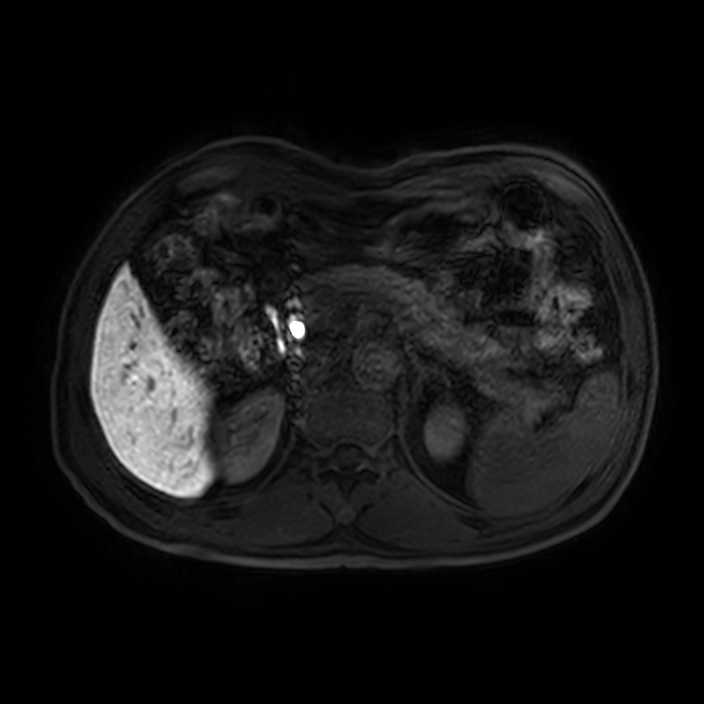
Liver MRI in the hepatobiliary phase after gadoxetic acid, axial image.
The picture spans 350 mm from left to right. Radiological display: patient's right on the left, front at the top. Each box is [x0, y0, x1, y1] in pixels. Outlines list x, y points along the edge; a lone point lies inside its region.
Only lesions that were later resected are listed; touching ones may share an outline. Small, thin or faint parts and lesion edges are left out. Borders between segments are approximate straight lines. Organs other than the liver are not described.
{"segment V": "outline 124,260 155,319 203,379 94,401 92,360 96,338 108,292", "segment VI": "outline 200,380 209,386 201,406 201,443 211,477 195,495 174,495 140,479 120,461 108,443 94,402"}
No resected lesion lies on this slice.